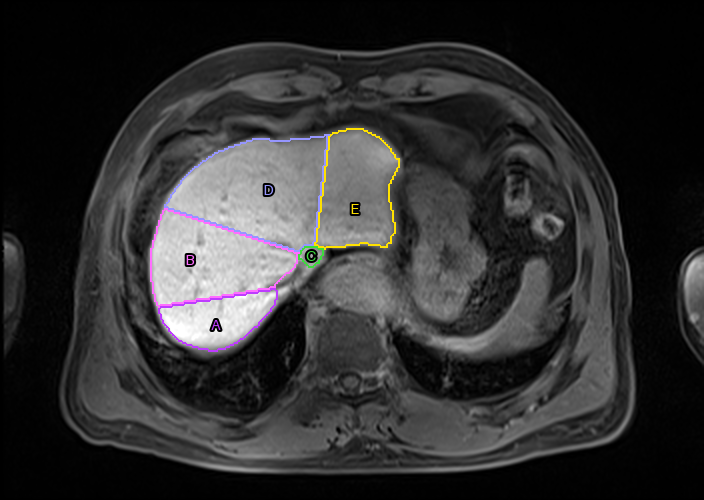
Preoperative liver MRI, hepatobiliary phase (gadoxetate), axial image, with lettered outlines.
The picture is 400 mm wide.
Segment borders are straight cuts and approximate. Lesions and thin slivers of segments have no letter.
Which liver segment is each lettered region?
A: Couinaud segment VII
B: Couinaud segment VIII
C: Couinaud segment I
D: Couinaud segment IV
E: Couinaud segment II